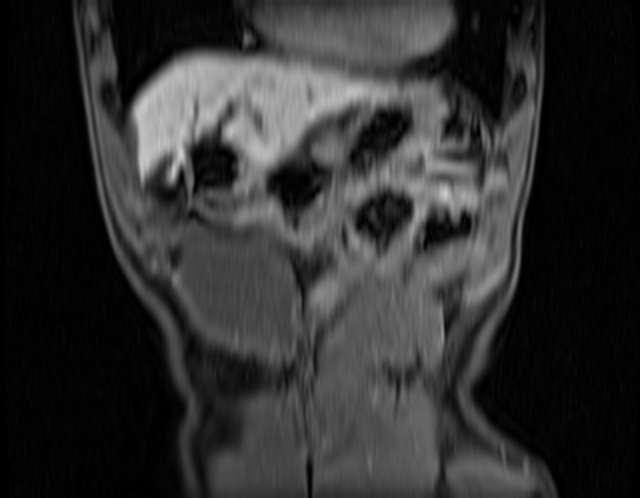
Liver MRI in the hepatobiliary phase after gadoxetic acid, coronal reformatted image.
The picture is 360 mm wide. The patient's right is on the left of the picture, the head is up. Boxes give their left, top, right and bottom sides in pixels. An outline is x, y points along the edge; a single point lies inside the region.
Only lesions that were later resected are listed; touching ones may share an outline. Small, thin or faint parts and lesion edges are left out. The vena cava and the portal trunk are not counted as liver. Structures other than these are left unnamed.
Liver: outline (187, 56) (278, 56) (281, 62) (366, 68) (369, 75) (383, 76) (377, 85) (390, 87) (393, 98) (353, 105) (338, 117) (319, 117) (318, 130) (303, 132) (305, 147) (285, 155) (268, 180) (243, 180) (238, 157) (244, 150) (223, 142) (220, 130) (167, 148) (142, 178) (140, 138) (130, 122) (134, 94) (143, 81) (154, 81).
No resected lesion lies on this slice.